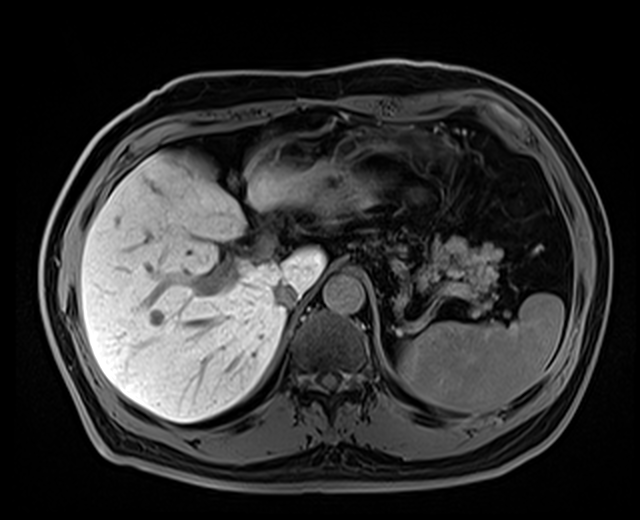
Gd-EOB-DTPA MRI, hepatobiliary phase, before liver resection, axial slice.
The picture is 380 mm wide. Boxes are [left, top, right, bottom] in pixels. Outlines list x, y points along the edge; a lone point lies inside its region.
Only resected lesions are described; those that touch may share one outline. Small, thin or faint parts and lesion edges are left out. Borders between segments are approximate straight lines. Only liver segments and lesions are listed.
{"segment I": "outline 304,248 319,250 325,258 325,265 315,283 309,289 306,289 301,294 301,297 298,297 298,292 291,285 280,283 270,287 262,279 258,271 262,264 281,262 289,258 294,252", "segment III": "outline 256,170 285,170 309,176 313,182 313,195 301,203 276,203 262,211 254,207 248,197 250,174", "segment IV": "outline 156,154 189,156 205,164 213,181 237,202 245,222 241,233 233,239 208,241 118,187 130,172", "segment VII": "outline 270,302 283,310 283,325 265,369 253,387 235,403 195,421 168,419 128,397 104,373 94,353 100,348", "segment VIII": "outline 116,188 215,246 215,263 191,282 196,294 215,296 231,290 240,281 240,264 249,262 271,288 273,301 94,349 82,305 82,256 92,224", "lesion": "outline 152,308 159,308 165,314 165,319 163,320 161,327 154,327 153,325 150,325 148,316 150,315 150,310; in segment VIII; 13 mm across on this slice; darker than the surrounding parenchyma"}